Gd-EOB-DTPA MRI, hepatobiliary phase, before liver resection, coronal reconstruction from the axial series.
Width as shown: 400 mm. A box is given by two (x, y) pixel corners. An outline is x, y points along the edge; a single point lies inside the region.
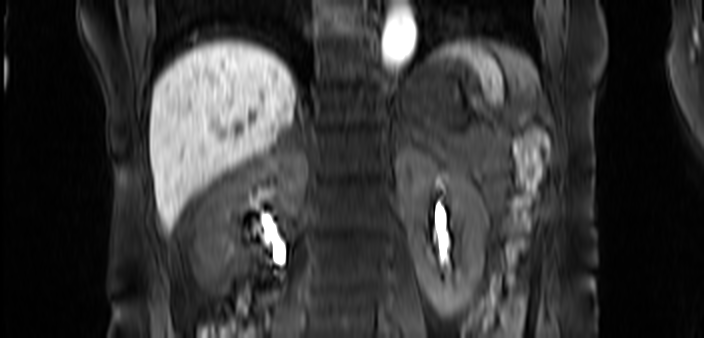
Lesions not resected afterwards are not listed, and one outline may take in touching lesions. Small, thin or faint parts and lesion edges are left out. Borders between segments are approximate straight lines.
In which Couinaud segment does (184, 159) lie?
Segment VI.
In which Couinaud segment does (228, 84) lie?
Segment VII.
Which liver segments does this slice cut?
Segments II, VI and VII.